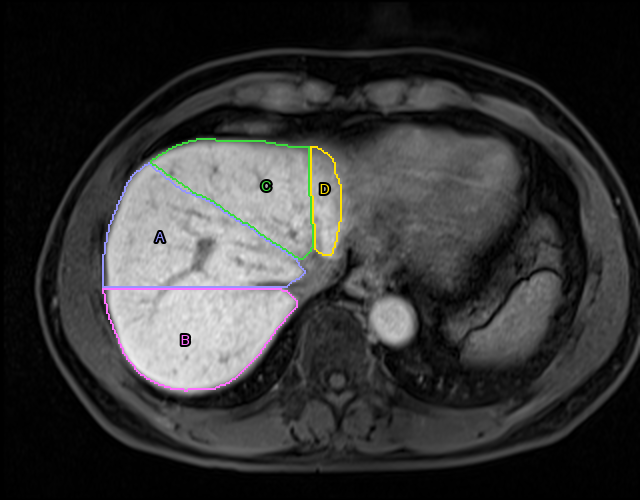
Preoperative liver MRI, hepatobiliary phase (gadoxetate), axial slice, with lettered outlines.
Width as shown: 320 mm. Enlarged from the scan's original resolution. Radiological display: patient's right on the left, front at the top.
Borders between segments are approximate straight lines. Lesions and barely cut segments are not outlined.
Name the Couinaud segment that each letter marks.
A: Couinaud segment VIII
B: Couinaud segment VII
C: Couinaud segment IV
D: Couinaud segment II